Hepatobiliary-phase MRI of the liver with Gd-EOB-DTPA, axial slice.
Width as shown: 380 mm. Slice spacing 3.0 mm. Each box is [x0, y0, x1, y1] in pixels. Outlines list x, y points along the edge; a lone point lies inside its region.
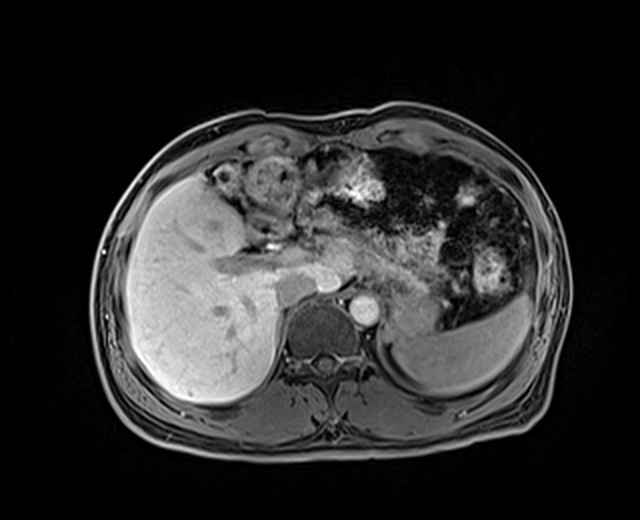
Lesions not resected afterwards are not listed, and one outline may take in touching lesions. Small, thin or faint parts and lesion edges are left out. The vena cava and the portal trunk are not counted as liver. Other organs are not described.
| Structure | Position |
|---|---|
| liver | box [126, 178, 277, 405] and point (337, 267) |
| spleen | outline 516,296 525,296 529,302 529,317 521,335 489,373 471,383 457,387 428,385 416,379 394,351 398,340 437,338 438,334 489,320 |
No lesion that was later resected is cut by this slice.